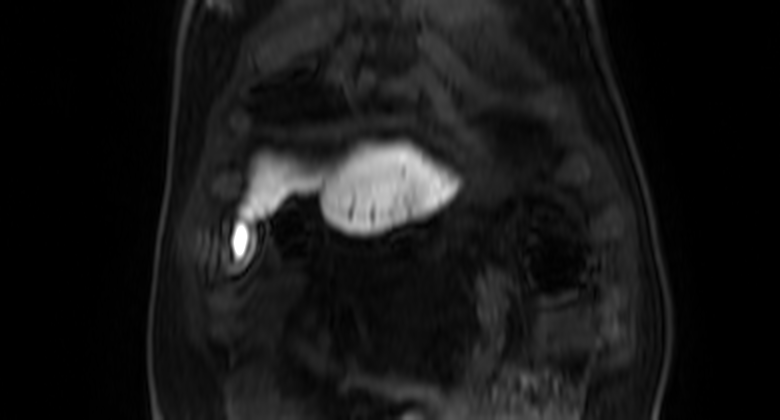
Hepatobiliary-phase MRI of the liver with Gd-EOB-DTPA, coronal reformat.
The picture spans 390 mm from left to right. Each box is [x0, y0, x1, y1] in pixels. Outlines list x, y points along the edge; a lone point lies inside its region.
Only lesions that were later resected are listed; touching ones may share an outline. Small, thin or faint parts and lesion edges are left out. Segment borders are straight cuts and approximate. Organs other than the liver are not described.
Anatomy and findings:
- Segment 3: outline 355,152 426,152 441,157 433,168 444,168 451,180 463,182 424,223 385,231 382,239 353,239 328,222 320,206 320,189 326,182 323,176 350,170 350,163 340,161
- Segment 4: (271, 187)
No lesion that was later resected is cut by this slice.